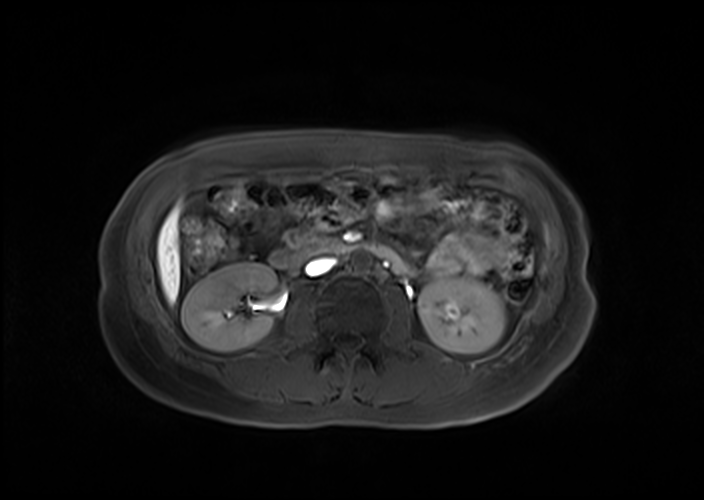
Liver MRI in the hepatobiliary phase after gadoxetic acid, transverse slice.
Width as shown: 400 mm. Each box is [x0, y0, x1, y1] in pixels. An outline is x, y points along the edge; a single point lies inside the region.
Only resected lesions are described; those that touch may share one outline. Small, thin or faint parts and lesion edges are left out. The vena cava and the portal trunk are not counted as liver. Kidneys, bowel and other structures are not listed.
Liver: [158, 202, 179, 305]. Right paraspinal musculature: (266, 378). The left paraspinal musculature lies at (402, 380).
This slice passes through no resected lesion.